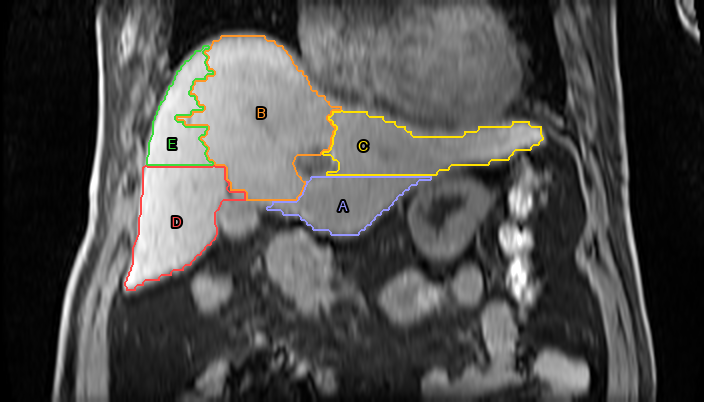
Hepatobiliary-phase MRI of the liver with Gd-EOB-DTPA, coronal reconstruction from the axial series, with regions outlined and lettered.
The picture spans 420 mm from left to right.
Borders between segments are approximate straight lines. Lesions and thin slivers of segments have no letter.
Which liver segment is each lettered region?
A: segment III
B: segment IV
C: segment II
D: segment V
E: segment VIII